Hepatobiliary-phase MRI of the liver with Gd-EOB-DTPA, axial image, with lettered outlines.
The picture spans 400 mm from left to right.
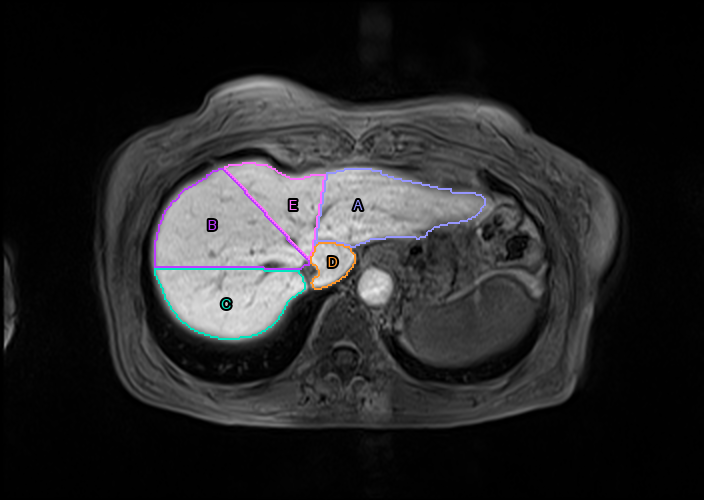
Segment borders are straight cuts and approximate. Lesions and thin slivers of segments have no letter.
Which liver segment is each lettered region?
A: Couinaud segment II
B: Couinaud segment VIII
C: Couinaud segment VII
D: Couinaud segment I
E: Couinaud segment IV